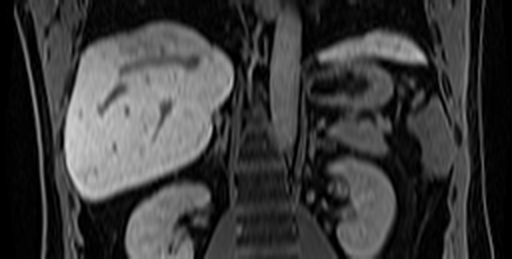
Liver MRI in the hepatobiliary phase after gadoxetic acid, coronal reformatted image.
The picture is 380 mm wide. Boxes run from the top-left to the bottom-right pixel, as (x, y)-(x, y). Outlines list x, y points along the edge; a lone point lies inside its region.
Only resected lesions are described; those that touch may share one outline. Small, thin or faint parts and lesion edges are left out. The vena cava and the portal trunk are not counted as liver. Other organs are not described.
{"liver": "(64, 20)-(235, 201) and (316, 28)-(425, 64)", "spleen": "(408, 93)-(451, 169)"}